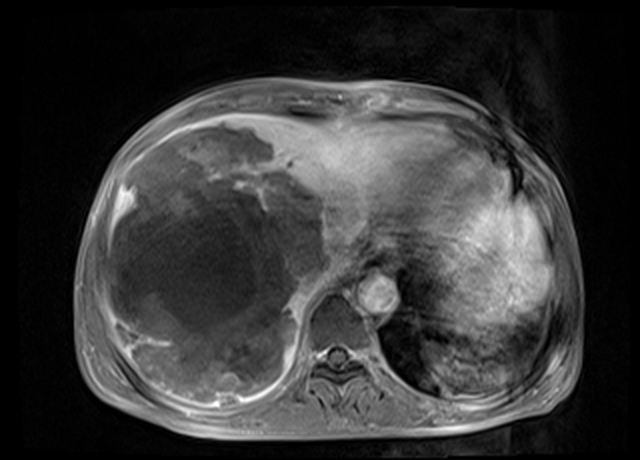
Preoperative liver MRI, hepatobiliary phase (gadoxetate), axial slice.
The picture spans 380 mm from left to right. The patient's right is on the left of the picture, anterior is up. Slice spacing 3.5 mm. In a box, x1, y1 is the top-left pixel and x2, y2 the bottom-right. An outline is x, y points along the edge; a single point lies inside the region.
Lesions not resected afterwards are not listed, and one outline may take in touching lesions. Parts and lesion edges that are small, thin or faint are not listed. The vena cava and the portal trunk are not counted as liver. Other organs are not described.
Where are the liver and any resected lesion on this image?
The liver is seen at x1=100 y1=116 x2=397 y2=407 and x1=442 y1=188 x2=555 y2=325. The lesion occupies x1=100 y1=122 x2=345 y2=407, 170 mm across on this slice, hypointense to the surrounding liver.